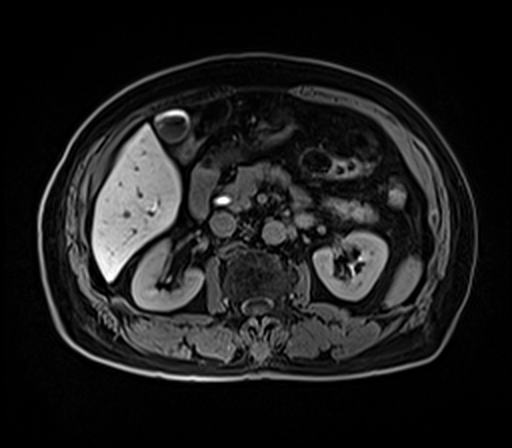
Gd-EOB-DTPA MRI, hepatobiliary phase, before liver resection, axial slice.
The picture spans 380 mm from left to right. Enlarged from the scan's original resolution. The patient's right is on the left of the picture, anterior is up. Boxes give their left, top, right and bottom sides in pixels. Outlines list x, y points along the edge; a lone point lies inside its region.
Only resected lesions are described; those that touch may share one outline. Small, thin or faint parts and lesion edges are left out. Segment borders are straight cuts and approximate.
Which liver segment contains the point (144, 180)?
Couinaud segment V.
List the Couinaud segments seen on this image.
Couinaud segments V and VI.